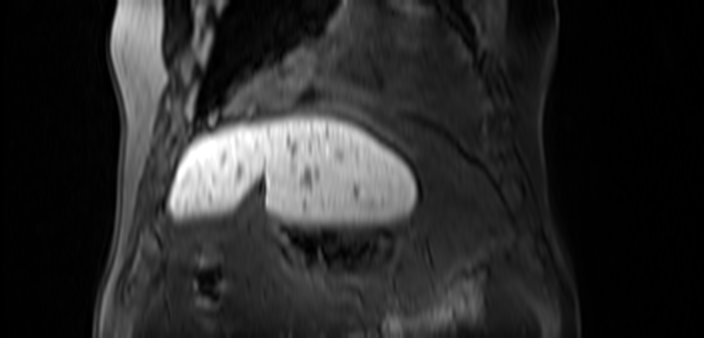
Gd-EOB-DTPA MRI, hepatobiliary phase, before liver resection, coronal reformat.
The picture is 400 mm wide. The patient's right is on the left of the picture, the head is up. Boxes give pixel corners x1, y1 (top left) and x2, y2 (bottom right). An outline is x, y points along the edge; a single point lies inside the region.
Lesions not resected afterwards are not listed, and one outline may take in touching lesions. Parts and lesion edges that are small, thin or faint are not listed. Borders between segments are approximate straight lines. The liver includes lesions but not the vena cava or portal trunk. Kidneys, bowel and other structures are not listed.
The liver lies at x1=168 y1=116 x2=419 y2=226.
No lesion that was later resected is cut by this slice.